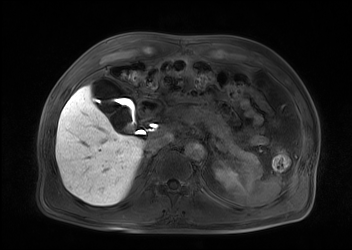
Preoperative liver MRI, hepatobiliary phase (gadoxetate), axial image.
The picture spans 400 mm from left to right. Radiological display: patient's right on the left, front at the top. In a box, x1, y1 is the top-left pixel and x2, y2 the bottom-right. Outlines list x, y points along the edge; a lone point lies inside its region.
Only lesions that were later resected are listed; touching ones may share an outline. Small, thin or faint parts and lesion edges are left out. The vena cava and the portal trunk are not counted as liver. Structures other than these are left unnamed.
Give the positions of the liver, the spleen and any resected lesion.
The liver occupies x1=56 y1=87 x2=142 y2=205. The spleen occupies x1=248 y1=181 x2=278 y2=204.